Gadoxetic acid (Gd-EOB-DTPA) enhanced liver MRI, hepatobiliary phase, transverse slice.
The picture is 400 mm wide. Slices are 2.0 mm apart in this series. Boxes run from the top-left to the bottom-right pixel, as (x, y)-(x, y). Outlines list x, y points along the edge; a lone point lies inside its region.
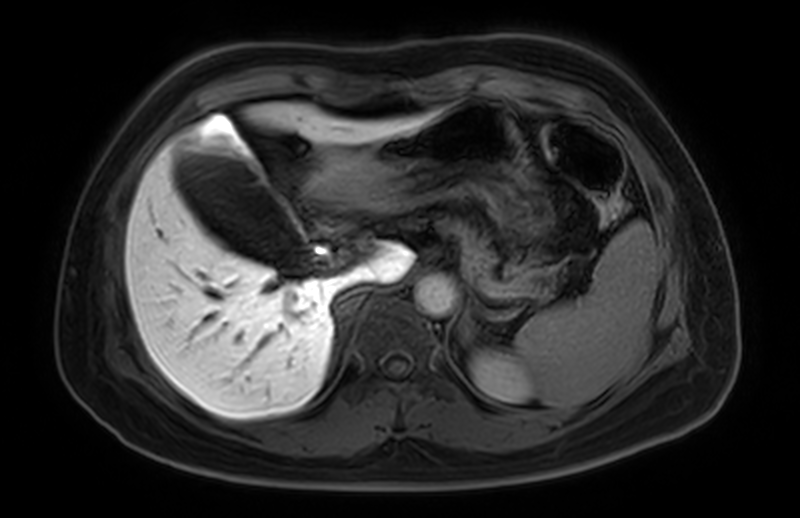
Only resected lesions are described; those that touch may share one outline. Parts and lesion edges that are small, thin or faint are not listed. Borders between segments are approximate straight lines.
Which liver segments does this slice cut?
S1, S3, S4, S5 and S6.
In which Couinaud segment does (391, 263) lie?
S1.
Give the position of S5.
Outline (158, 156) (169, 160) (171, 185) (199, 229) (224, 252) (267, 268) (271, 277) (265, 287) (270, 292) (301, 286) (308, 280) (337, 278) (339, 287) (333, 295) (214, 297) (189, 303) (132, 305) (124, 263) (126, 230) (138, 186).
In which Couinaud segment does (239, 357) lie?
S6.